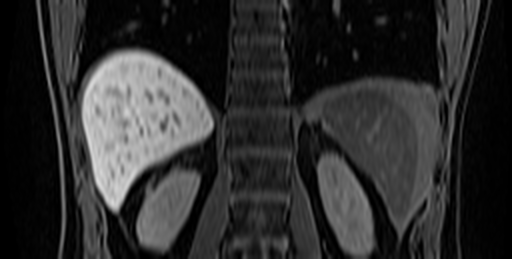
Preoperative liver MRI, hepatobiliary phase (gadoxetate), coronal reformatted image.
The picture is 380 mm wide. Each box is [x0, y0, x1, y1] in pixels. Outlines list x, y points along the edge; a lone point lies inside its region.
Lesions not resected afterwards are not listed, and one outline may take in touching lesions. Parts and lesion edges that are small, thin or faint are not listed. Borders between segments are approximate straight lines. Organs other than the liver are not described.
Segment VI: outline 83,117 213,117 215,124 204,141 198,141 196,145 178,145 172,153 165,154 164,161 151,161 141,169 131,183 119,213 112,213 108,209 108,203 98,193 90,146 82,124. Segment VII: [80, 49, 213, 116].
This slice passes through no resected lesion.